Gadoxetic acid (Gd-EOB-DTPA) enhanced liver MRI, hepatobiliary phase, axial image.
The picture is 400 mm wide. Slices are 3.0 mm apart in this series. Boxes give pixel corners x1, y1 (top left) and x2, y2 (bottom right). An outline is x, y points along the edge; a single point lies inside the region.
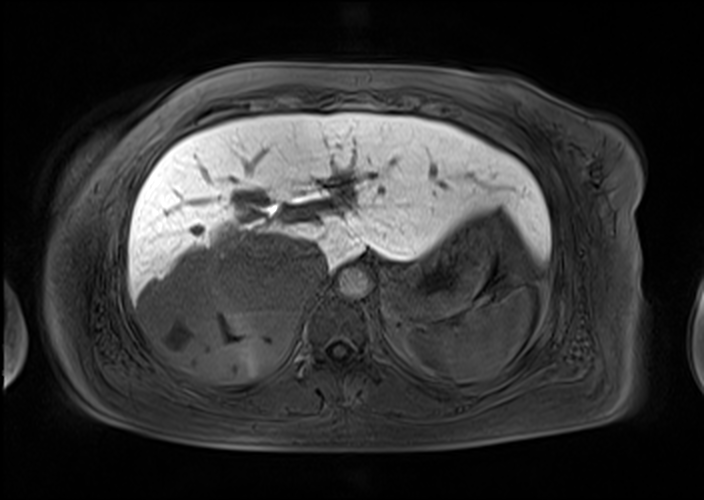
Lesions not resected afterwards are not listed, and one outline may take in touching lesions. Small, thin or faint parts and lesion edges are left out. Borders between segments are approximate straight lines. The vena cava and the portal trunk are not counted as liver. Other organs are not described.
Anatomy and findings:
- Liver: x1=126 y1=112 x2=551 y2=385
- Spleen: x1=448 y1=288 x2=533 y2=379
- Liver lesion: x1=136 y1=226 x2=313 y2=381; lying in segment 6; longest diameter 101 mm here; hypointense to the surrounding liver